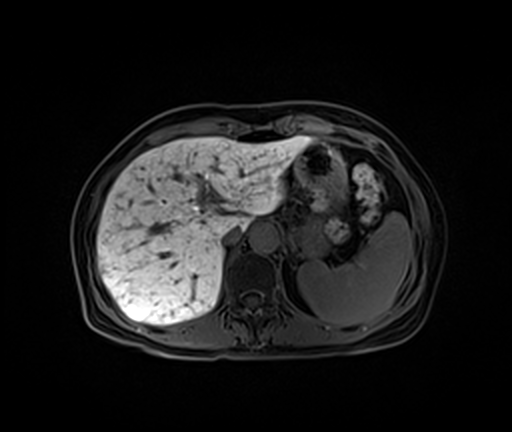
Gadoxetic acid (Gd-EOB-DTPA) enhanced liver MRI, hepatobiliary phase, axial slice.
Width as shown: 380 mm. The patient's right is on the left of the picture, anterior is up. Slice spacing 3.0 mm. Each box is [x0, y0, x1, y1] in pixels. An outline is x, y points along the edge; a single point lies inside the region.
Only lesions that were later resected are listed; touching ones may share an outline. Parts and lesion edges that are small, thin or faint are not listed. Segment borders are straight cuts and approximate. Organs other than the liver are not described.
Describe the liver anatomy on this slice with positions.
S1 is seen at outline 232,212 249,214 253,216 253,219 243,231 239,227 234,227 227,233 222,233 216,225 216,218 220,214 231,214. S2 is seen at outline 296,136 307,138 307,143 279,174 281,199 271,211 257,215 228,211 224,207 224,200 218,190 213,185 206,187 186,141 186,138 225,138 244,144 267,144. S4 occupies outline 182,138 185,138 205,184 197,192 195,201 200,212 213,208 217,214 215,221 202,219 163,199 116,181 122,170 140,154. S7: outline 216,244 221,244 223,250 219,291 215,303 199,315 173,323 150,323 143,319 134,319 120,307 104,283 106,270 115,270. S8 lies at outline 116,182 163,200 202,220 215,222 217,229 223,234 221,243 104,271 100,265 96,240 106,198.
No lesion that was later resected is cut by this slice.